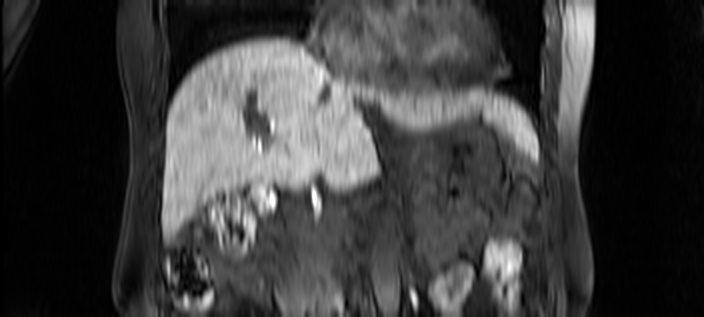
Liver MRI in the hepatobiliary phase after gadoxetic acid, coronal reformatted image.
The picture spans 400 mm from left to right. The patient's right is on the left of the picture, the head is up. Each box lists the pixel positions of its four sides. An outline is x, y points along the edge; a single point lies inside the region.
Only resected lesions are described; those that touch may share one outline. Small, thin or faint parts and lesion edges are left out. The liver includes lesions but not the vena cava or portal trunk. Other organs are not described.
The liver occupies outline (255, 37) (286, 37) (345, 90) (486, 95) (501, 106) (520, 106) (539, 157) (515, 147) (518, 138) (503, 121) (489, 121) (488, 110) (403, 121) (376, 94) (359, 94) (353, 104) (371, 133) (379, 165) (374, 179) (354, 189) (329, 189) (322, 173) (313, 175) (314, 189) (243, 184) (216, 200) (197, 200) (163, 237) (172, 101) (205, 58).
This slice passes through no resected lesion.